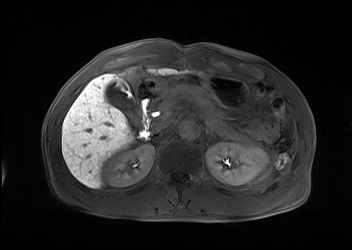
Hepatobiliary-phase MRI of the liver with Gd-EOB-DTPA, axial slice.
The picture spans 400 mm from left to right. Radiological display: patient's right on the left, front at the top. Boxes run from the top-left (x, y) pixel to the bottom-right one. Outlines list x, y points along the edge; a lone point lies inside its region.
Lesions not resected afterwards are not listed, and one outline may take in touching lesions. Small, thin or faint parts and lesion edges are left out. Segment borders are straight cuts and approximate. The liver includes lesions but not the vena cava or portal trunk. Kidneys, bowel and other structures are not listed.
The liver lies at outline 127,70 130,70 130,72 122,76 117,76 105,88 104,98 111,106 118,109 125,117 131,127 133,140 127,146 125,146 124,149 104,161 100,169 100,181 102,187 91,188 74,177 65,161 62,153 62,124 66,113 90,81 105,73 116,74 and outline 149,68 150,69 160,69 161,68 175,68 177,70 188,70 189,71 187,73 185,73 184,74 172,74 171,75 160,75 159,74 154,74 153,73 152,74 150,74 149,73 148,73 146,71 146,69 148,69. The right paraspinal musculature lies at (144, 203). The left paraspinal musculature is seen at (211, 202).